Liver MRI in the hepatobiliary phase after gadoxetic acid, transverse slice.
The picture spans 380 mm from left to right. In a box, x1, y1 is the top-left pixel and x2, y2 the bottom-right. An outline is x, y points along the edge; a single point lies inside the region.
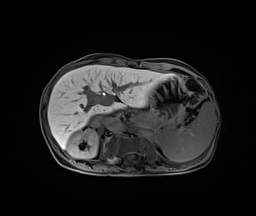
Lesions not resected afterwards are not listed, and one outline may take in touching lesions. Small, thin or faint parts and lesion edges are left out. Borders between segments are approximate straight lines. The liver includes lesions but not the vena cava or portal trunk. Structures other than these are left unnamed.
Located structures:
- Liver: outline 90,65 105,65 117,68 124,67 148,70 162,74 169,74 169,76 161,80 148,92 143,106 139,107 126,104 124,107 107,113 96,112 91,114 84,125 74,130 68,136 63,148 54,137 48,120 48,108 51,93 62,76 73,70
- Spleen: outline 206,102 211,104 213,110 213,132 204,150 199,155 190,160 178,161 167,158 163,154 159,144 160,134 165,130 174,131 177,129 188,126 200,112 203,104
This slice passes through no resected lesion.